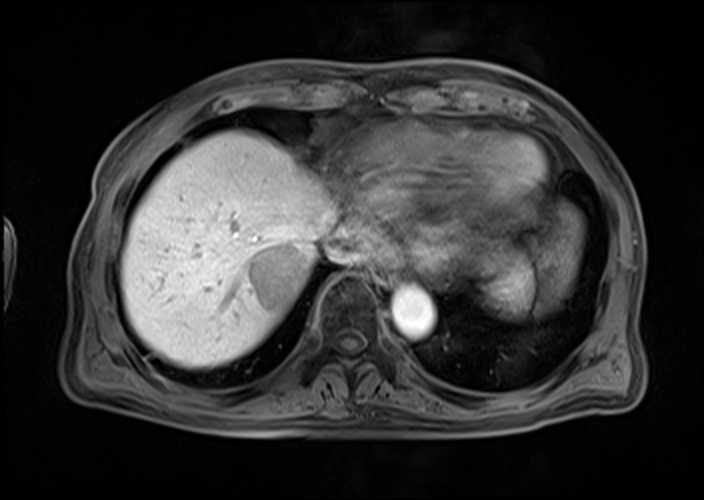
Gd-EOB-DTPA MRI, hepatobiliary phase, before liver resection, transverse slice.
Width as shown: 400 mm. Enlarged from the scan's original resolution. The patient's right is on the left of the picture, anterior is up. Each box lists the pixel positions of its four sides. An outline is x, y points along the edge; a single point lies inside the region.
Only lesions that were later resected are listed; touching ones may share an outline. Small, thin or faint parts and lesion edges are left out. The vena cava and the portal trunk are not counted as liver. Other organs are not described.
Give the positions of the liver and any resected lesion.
The liver lies at outline (224, 130) (251, 132) (283, 150) (314, 186) (325, 190) (331, 200) (331, 221) (327, 233) (321, 236) (323, 241) (313, 246) (317, 257) (311, 264) (309, 279) (267, 337) (249, 353) (228, 359) (227, 363) (190, 367) (148, 347) (130, 325) (122, 297) (122, 246) (128, 237) (130, 216) (156, 174) (198, 140). The liver lesion is seen at outline (274, 246) (291, 246) (297, 250) (299, 273) (283, 301) (273, 309) (266, 309) (260, 305) (252, 287) (250, 264), measuring 39 mm on this slice, hypointense relative to the liver.